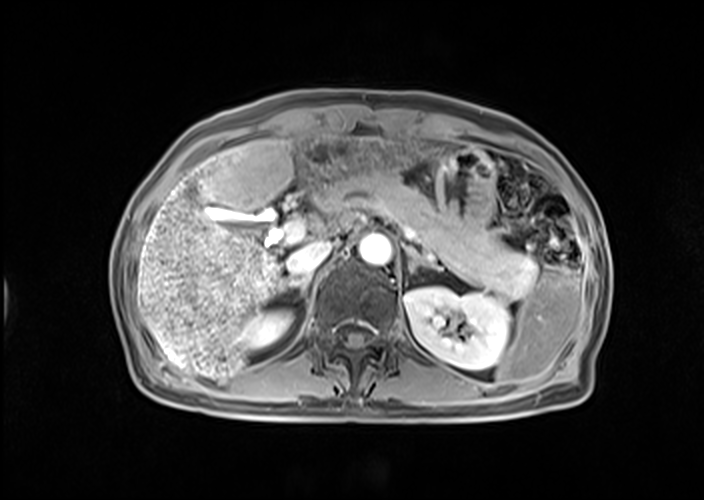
Gd-EOB-DTPA MRI, hepatobiliary phase, before liver resection, transverse slice.
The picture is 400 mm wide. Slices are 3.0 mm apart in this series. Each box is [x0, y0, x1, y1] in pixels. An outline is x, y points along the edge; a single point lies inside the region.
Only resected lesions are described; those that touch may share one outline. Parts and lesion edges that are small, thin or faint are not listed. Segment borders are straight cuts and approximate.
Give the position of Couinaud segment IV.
Outline 260,138 291,140 295,170 291,183 267,205 259,209 230,209 206,201 198,209 172,193 178,180 208,158.
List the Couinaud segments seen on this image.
Couinaud segments III, IV, V and VI.
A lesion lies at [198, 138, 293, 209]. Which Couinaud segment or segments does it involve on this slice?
Couinaud segment IV.
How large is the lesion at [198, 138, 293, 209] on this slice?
About 58 mm.
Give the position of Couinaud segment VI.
Outline 202,288 283,288 279,295 256,303 243,316 239,332 241,367 229,377 206,377 172,363 138,309 138,292.
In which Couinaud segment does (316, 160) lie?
Couinaud segment III.
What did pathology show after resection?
Hepatocellular carcinoma.